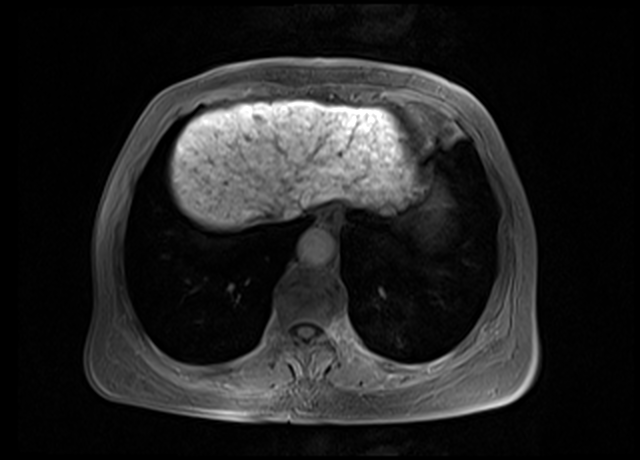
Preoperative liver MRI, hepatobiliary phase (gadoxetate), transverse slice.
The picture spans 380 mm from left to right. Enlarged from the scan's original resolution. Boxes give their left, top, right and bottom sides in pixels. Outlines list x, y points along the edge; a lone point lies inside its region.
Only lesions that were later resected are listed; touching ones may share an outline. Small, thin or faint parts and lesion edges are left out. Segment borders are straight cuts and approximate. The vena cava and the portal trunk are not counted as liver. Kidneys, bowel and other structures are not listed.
The liver lies at left=172, top=100, right=415, bottom=227. The spleen is seen at left=414, top=210, right=455, bottom=249.